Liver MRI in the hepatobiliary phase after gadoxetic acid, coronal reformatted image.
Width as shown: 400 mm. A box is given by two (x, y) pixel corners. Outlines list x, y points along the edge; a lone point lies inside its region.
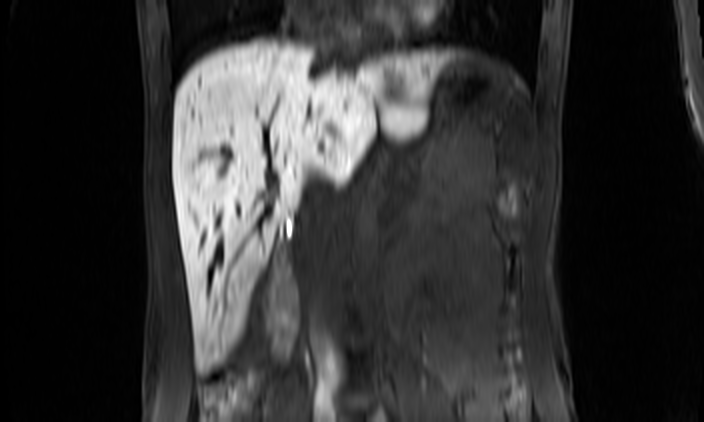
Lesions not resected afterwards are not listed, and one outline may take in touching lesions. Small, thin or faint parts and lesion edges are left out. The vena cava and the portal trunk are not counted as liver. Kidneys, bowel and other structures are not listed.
Liver: outline (231, 42) (280, 42) (299, 53) (345, 58) (467, 56) (437, 69) (425, 91) (429, 114) (420, 136) (400, 141) (382, 130) (381, 120) (344, 189) (309, 175) (291, 225) (277, 228) (267, 267) (251, 286) (253, 299) (239, 323) (247, 336) (229, 344) (228, 358) (195, 374) (172, 188) (172, 96) (199, 58). The spleen is seen at outline (513, 116) (524, 116) (531, 133) (529, 162) (525, 172) (518, 178) (510, 172) (508, 154) (504, 151) (504, 133) (508, 130).
This slice passes through no resected lesion.